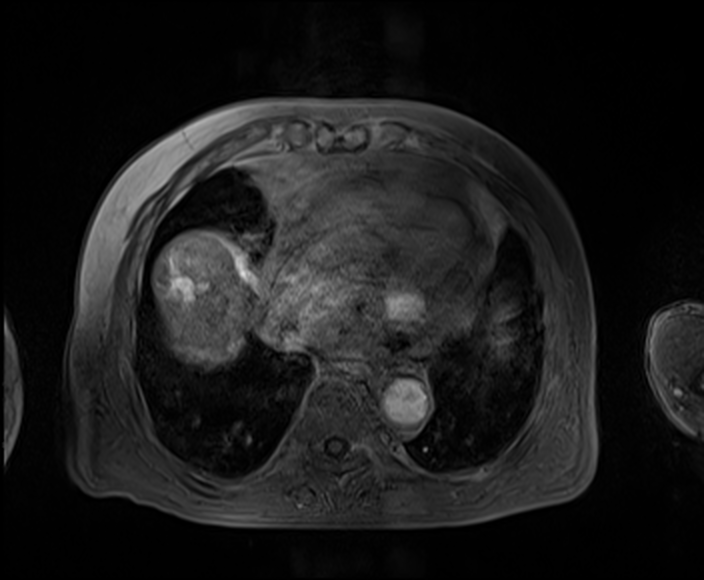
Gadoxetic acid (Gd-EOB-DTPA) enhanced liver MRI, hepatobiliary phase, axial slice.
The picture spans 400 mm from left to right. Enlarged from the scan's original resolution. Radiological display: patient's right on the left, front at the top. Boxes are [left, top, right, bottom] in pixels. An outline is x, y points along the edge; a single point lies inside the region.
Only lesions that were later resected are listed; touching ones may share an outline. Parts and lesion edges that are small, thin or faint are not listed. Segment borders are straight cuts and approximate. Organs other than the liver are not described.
{"segment 8": "(202, 282)", "liver lesion": "[156, 234, 259, 349]; located in segment 8; longest diameter 67 mm here"}